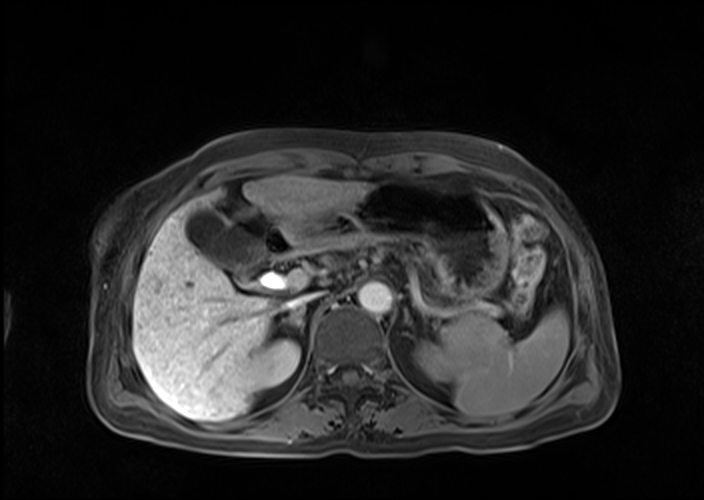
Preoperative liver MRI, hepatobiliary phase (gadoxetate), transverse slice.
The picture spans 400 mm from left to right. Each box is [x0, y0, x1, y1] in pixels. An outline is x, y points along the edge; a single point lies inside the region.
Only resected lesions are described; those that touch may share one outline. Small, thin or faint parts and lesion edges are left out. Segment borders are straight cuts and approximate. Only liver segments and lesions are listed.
Segment III (left lateral section, inferior) occupies [244, 176, 371, 217]. Segment IV (left medial section) is seen at outline 222,186 225,188 225,197 221,201 194,205 187,210 183,219 174,213 176,208 192,198. Segment V (right anterior section, inferior): outline 172,212 183,220 183,237 191,251 217,268 236,294 267,300 269,305 265,311 184,313 132,319 138,272 144,265 156,230. Segment VI (right posterior section, inferior) occupies [132, 312, 273, 421].